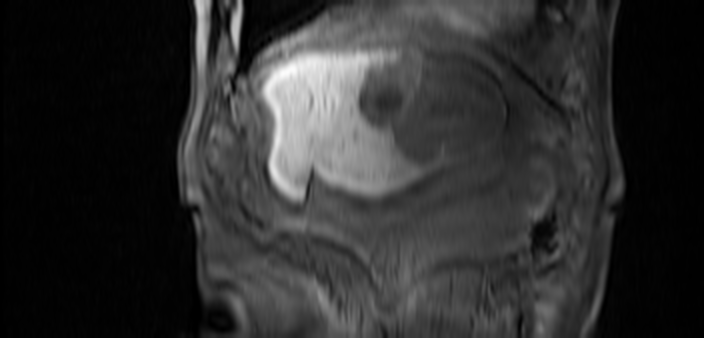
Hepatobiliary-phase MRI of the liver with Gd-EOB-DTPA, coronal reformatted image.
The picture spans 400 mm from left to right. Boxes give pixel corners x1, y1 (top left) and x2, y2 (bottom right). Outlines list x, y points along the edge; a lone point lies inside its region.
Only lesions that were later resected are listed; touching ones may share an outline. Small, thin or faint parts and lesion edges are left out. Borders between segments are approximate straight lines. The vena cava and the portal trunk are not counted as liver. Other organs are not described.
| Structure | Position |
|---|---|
| liver | x1=266 y1=48 x2=509 y2=205 |
| lesion | x1=356 y1=48 x2=503 y2=168; lying in segment II with extension into segment III; longest diameter 85 mm here; darker than the surrounding parenchyma |